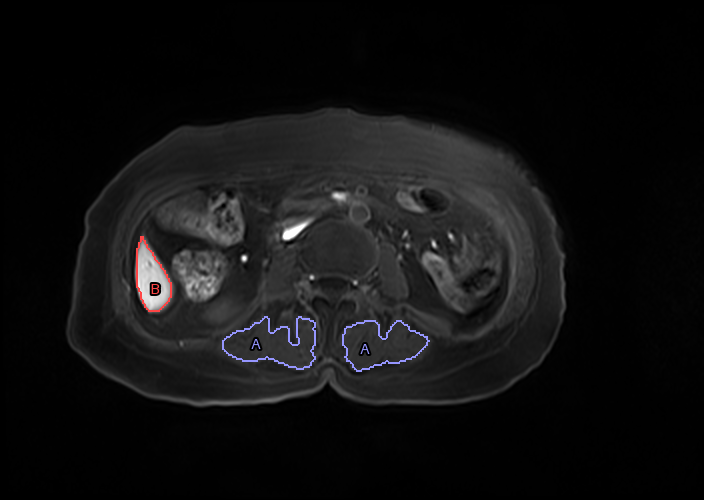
Gadoxetic acid (Gd-EOB-DTPA) enhanced liver MRI, hepatobiliary phase, transverse slice, with regions outlined and lettered.
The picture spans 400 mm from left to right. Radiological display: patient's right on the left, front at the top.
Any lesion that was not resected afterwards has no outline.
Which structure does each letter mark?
A: paraspinal muscle group (erector spinae)
B: liver